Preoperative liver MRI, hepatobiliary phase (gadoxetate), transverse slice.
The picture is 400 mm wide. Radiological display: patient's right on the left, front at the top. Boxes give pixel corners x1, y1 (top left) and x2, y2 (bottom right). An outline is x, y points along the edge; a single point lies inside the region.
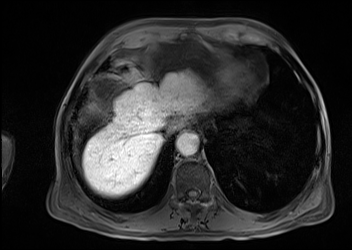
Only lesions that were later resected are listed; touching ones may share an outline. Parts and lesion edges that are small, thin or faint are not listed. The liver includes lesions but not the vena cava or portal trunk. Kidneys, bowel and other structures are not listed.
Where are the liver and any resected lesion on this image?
Liver: outline 185,71 194,74 205,89 206,97 202,103 202,108 187,115 172,112 165,117 162,124 155,131 155,133 161,137 158,151 147,175 136,187 119,195 104,194 93,188 85,176 84,152 89,140 113,120 116,99 139,83 148,83 157,87 167,74.
This slice passes through no resected lesion.